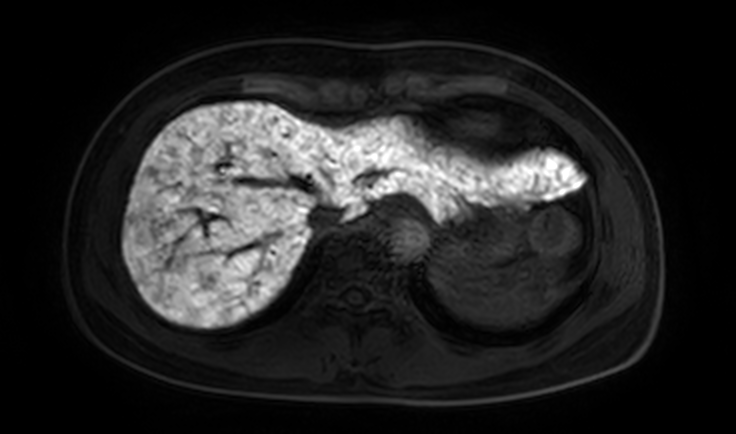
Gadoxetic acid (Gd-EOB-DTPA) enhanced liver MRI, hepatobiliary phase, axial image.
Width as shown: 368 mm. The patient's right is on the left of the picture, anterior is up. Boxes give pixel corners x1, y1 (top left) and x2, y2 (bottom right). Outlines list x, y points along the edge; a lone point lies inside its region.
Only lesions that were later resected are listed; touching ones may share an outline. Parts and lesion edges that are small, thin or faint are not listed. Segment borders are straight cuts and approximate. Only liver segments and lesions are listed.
Segment I: outline 356,192 361,192 364,196 371,198 371,201 369,202 369,207 363,210 363,213 352,215 348,211 348,208 342,203 342,200. Segment II occupies outline 376,118 401,120 436,148 488,164 559,150 575,158 585,179 555,197 470,205 439,221 430,219 411,191 377,197 356,191 338,199 334,126 365,126. Segment IV occupies outline 244,100 281,106 292,114 333,126 337,199 320,191 218,107 224,102. Segment VII is seen at outline 298,222 307,222 311,233 291,281 267,307 229,325 186,327 174,323 146,303 130,277 130,272 136,270. Segment VIII occupies outline 212,104 217,104 222,114 331,199 320,201 303,223 298,221 130,271 122,240 140,162 150,142 168,122 192,108. The hepatic lesion lies at x1=534 y1=206 x2=587 y2=259, 30 mm across on this slice, hypointense relative to the liver.